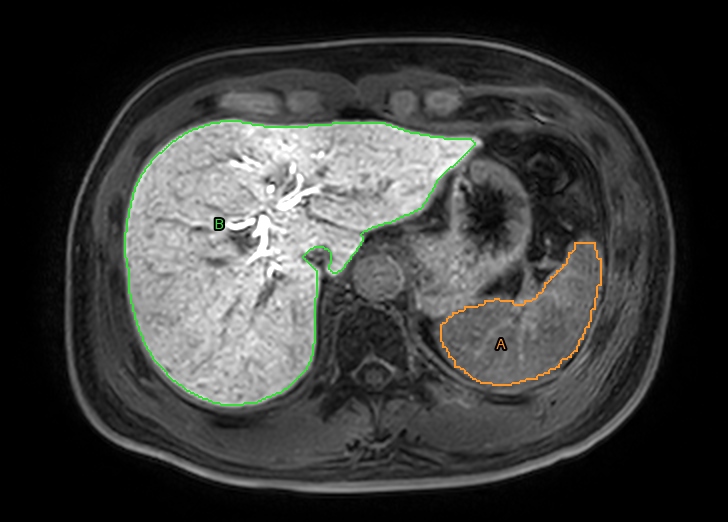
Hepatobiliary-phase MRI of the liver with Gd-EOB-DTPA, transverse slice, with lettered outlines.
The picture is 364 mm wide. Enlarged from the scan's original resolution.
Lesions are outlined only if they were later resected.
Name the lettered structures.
A: spleen
B: liver